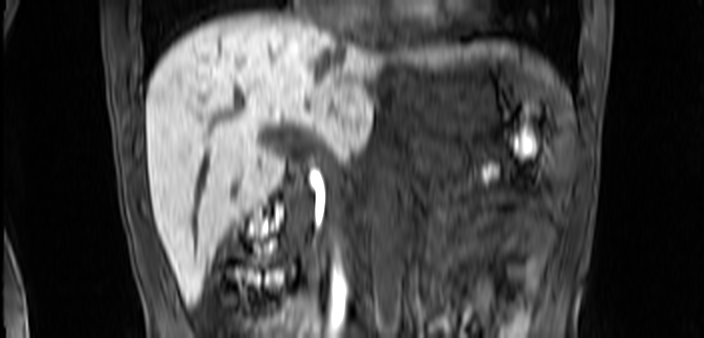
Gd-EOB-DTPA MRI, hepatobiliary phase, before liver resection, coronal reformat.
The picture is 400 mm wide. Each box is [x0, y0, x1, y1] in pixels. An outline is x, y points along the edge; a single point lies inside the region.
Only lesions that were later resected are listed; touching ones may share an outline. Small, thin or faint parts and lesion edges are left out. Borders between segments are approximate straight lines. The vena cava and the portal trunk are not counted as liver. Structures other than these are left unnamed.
{"liver": "outline 236,11 296,16 341,48 369,53 514,42 521,53 542,53 547,61 469,57 456,68 389,62 377,83 365,85 379,104 365,151 353,152 344,168 320,136 285,131 281,188 229,223 199,304 187,311 146,178 146,85 179,37", "spleen": "outline 563,132 567,137 575,138 577,146 573,151 577,162 571,165 567,180 569,188 563,199 557,200 554,191 548,188 550,180 541,179 540,175 556,157 554,138"}